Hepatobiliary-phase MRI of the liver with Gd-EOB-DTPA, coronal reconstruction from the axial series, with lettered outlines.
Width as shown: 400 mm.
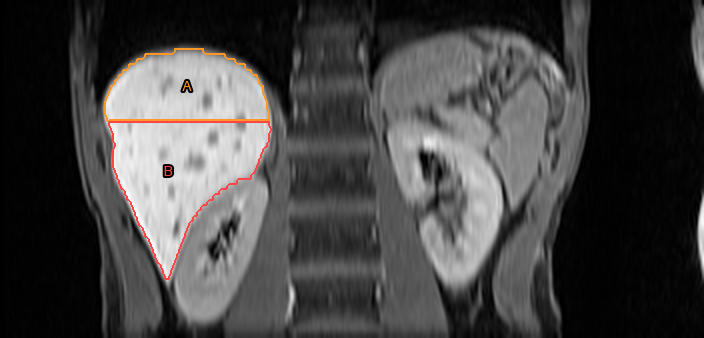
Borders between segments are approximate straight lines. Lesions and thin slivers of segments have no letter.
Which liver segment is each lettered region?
A: S7
B: S6